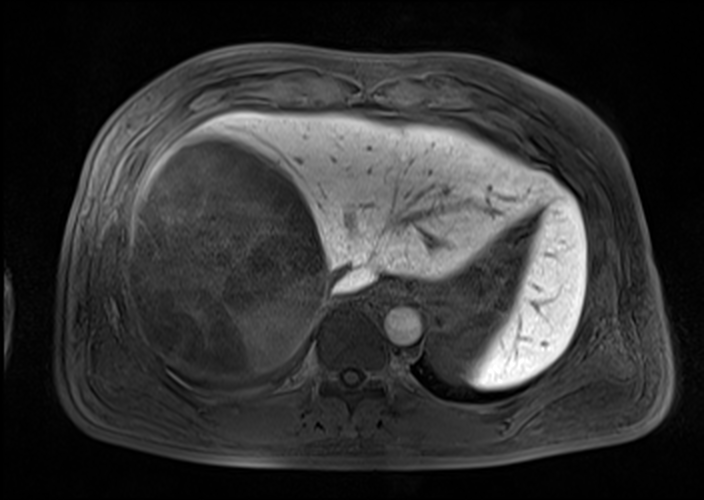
Hepatobiliary-phase MRI of the liver with Gd-EOB-DTPA, transverse slice.
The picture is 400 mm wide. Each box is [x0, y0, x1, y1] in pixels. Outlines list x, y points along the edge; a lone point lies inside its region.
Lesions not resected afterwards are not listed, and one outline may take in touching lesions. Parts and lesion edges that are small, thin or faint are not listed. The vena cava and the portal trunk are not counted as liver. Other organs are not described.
{"liver": "[126, 112, 587, 389]", "liver lesion": "[130, 136, 329, 377]; longest diameter 139 mm here; darker than the surrounding parenchyma"}